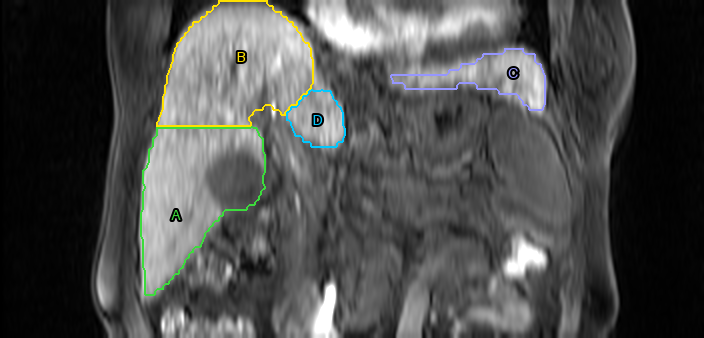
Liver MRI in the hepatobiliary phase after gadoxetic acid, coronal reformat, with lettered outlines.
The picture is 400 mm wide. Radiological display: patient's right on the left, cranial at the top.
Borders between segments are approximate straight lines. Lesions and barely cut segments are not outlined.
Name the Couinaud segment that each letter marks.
A: segment V
B: segment VIII
C: segment II
D: segment I